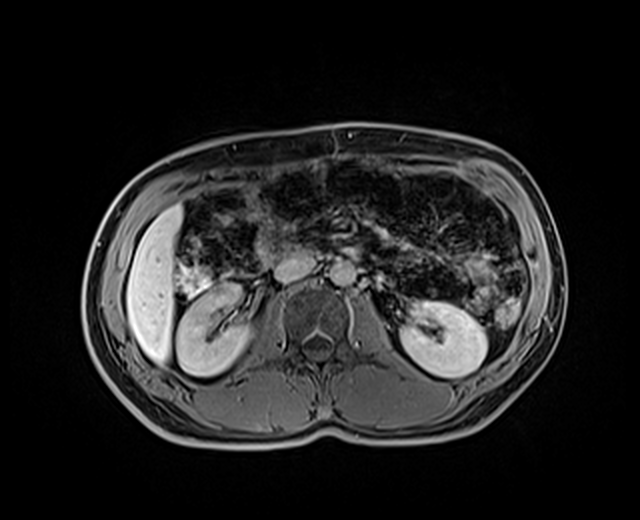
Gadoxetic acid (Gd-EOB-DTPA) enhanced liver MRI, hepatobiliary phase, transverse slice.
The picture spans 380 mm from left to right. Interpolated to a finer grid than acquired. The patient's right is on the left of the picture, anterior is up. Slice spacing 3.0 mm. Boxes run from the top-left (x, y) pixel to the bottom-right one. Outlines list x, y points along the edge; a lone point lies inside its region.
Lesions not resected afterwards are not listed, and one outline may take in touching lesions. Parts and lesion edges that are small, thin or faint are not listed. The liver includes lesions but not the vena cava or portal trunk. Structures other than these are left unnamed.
The liver is seen at outline 174,204 183,206 183,223 173,244 175,313 171,316 171,359 164,363 152,359 130,329 126,288 146,230. The right paraspinal muscle group lies at outline 274,370 286,376 309,376 315,382 317,393 311,402 309,417 301,427 234,427 208,417 194,401 200,392 235,388 254,376. Left paraspinal muscle group: outline 356,368 383,370 400,380 445,386 451,390 449,403 441,413 409,425 350,421 336,407 328,384 332,376.
No lesion that was later resected is cut by this slice.